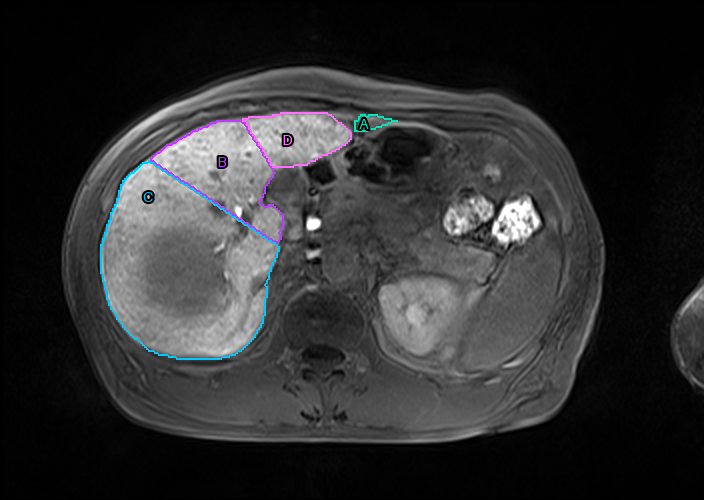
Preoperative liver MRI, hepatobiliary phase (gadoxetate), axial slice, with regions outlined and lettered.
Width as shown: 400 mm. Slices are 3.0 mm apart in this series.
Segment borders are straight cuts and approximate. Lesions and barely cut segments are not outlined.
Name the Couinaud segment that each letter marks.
A: segment III
B: segment V
C: segment VI
D: segment IV